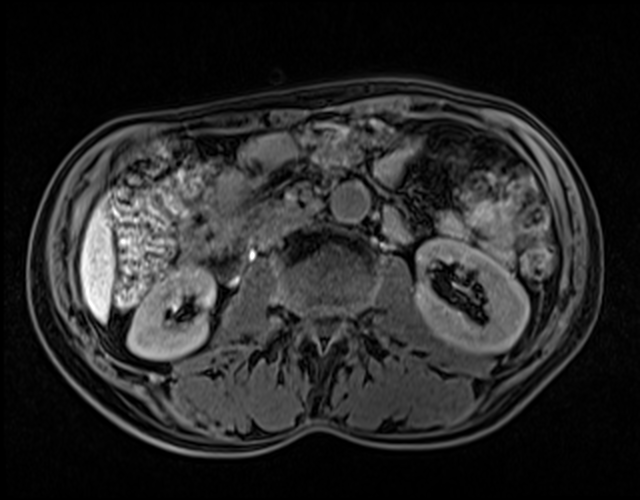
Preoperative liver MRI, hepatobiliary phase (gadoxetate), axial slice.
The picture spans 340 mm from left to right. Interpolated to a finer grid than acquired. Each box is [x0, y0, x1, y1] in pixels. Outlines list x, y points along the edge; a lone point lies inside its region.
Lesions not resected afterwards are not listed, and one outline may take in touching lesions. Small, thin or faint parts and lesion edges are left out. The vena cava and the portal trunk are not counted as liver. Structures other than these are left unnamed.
The liver occupies [82, 200, 113, 323]. The right back muscle group (paraspinal) is seen at [172, 360, 307, 431]. Left back muscle group (paraspinal): [334, 358, 473, 427].
This slice passes through no resected lesion.